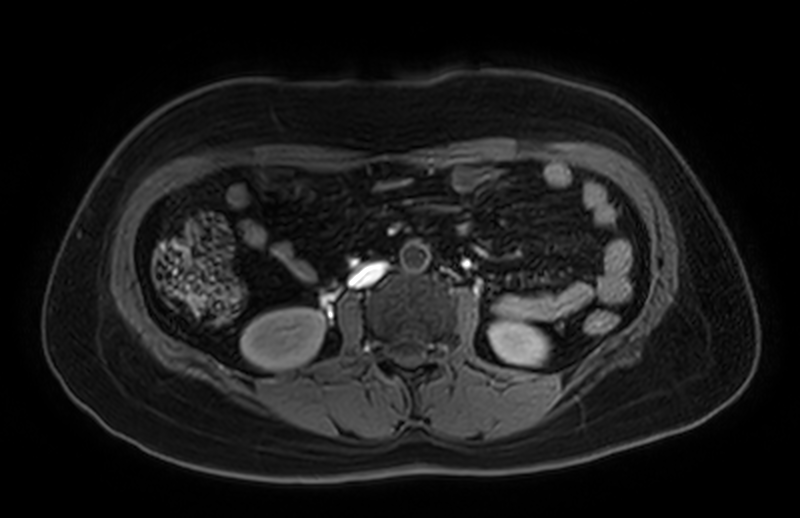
Preoperative liver MRI, hepatobiliary phase (gadoxetate), axial slice.
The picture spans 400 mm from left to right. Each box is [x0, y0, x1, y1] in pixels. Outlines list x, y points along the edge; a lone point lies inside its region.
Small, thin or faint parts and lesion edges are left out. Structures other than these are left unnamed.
The right paraspinal musculature lies at outline 300,378 320,386 377,380 382,386 399,390 403,419 383,439 362,439 351,431 330,433 301,419 276,413 256,391 258,380 293,382. The left paraspinal musculature lies at outline 460,374 487,376 487,385 500,392 538,378 557,378 559,387 533,421 509,433 488,435 482,427 465,439 442,439 428,429 430,418 422,413 416,382 449,376 449,393 453,394.